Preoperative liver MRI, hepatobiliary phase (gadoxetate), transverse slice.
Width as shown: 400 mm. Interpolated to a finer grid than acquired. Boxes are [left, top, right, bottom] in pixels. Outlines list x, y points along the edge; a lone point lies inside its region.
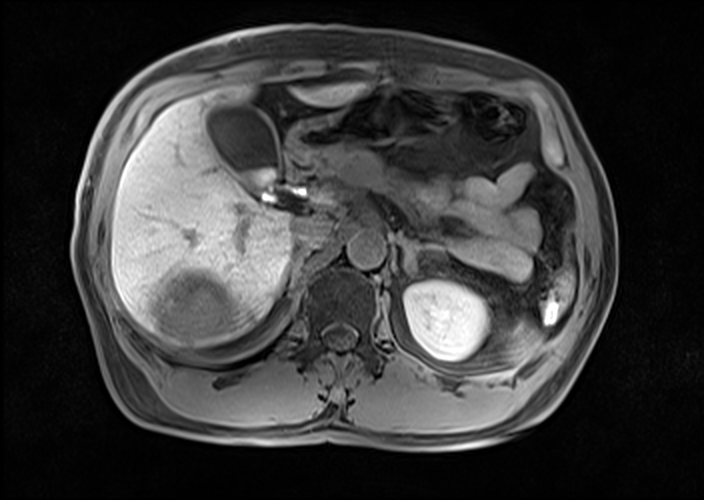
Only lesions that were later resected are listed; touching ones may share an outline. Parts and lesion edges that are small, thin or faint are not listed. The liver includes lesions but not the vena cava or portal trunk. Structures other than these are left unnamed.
The liver lies at [112, 84, 289, 347] and [288, 82, 369, 105]. The spleen is seen at [506, 334, 537, 361]. Right back muscle group (paraspinal): [168, 360, 331, 419]. The left back muscle group (paraspinal) lies at [344, 364, 509, 427]. The lesion occupies [148, 268, 239, 341], longest diameter 53 mm here, hypointense relative to the liver.